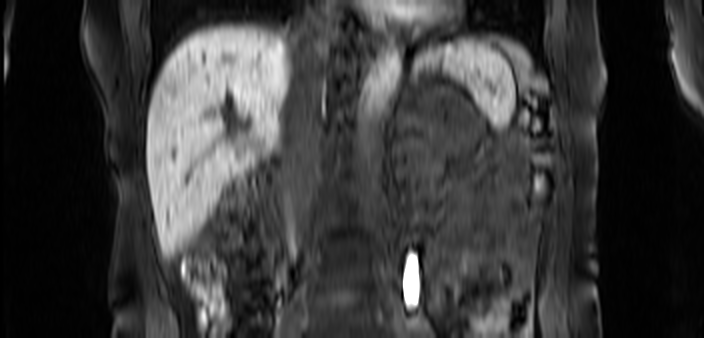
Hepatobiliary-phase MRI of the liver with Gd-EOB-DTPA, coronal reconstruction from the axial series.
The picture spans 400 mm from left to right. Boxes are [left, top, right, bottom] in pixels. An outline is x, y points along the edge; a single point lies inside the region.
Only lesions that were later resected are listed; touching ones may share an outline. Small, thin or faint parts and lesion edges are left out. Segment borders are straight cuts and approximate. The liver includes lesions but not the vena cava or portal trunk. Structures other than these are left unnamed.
The liver lies at box [146, 21, 287, 252] and outline 457,37 476,37 507,59 515,98 506,126 493,126 468,85 460,83 458,78 451,78 444,68 435,68 432,73 414,72 421,53 428,53 430,48 446,48.
No resected lesion lies on this slice.